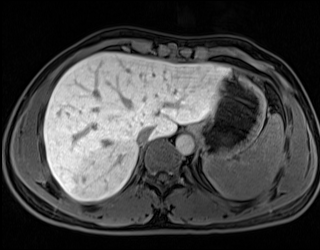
Gadoxetic acid (Gd-EOB-DTPA) enhanced liver MRI, hepatobiliary phase, transverse slice.
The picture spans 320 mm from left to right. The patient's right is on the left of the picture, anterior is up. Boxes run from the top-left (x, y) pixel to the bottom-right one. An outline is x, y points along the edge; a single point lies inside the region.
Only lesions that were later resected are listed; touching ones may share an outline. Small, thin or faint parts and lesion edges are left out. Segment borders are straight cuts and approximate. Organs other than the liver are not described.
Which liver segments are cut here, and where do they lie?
Couinaud segment I lies at (162, 126). Couinaud segment II lies at (191, 92). Couinaud segment IV lies at (141, 80). Couinaud segment VII lies at (87, 171). Couinaud segment VIII is seen at (85, 106). The hepatic lesion is seen at (72, 174) to (78, 183), located in Couinaud segment VII, 10 mm across on this slice.